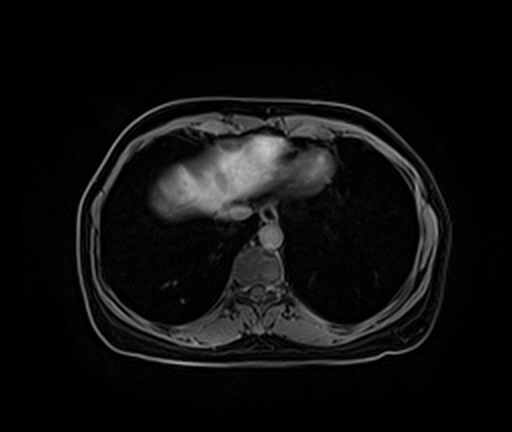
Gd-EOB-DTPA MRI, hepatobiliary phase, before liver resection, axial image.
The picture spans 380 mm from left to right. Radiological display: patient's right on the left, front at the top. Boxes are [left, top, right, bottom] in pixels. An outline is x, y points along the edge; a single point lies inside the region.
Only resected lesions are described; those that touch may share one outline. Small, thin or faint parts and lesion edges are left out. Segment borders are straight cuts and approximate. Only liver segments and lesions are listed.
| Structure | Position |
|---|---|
| segment II | [236, 138, 281, 197] |
| segment IV | outline 234,150 235,197 220,203 220,200 214,195 214,192 198,172 218,152 233,152 |
| segment VIII | outline 178,168 199,174 221,205 213,211 186,209 173,215 160,211 156,205 158,188 162,180 |